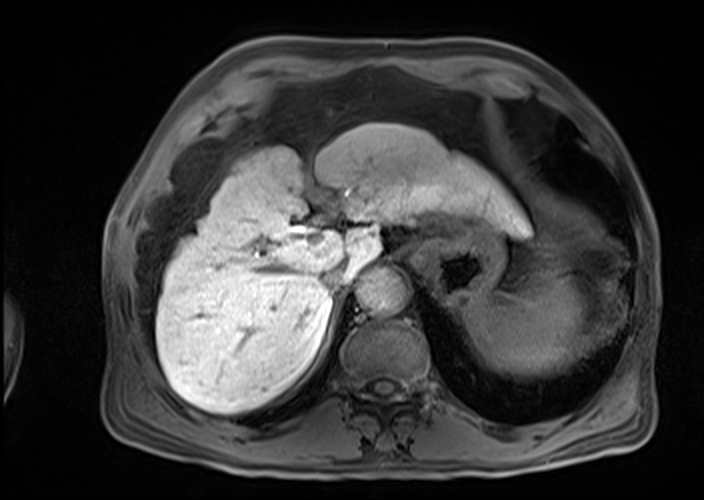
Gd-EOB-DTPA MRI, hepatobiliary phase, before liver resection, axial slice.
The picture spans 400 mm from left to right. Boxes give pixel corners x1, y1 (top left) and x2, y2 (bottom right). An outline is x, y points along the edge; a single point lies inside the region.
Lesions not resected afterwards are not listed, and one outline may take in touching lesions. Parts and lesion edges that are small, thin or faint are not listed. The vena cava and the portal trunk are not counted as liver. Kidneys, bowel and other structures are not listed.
The liver lies at box x1=156 y1=124 x2=531 y2=413. Spleen: outline 560,288 573,292 573,321 567,326 563,355 557,361 540,365 539,369 522,369 521,365 502,363 476,337 474,326 480,308 497,304 498,300 501,304 502,300 547,296 548,292.
No lesion that was later resected is cut by this slice.